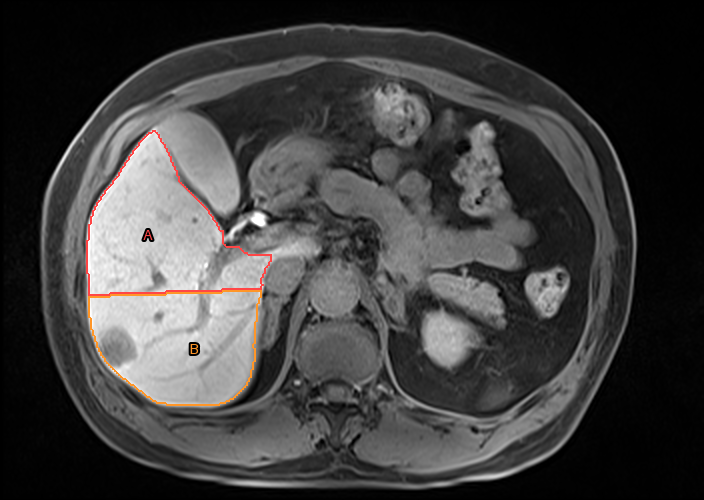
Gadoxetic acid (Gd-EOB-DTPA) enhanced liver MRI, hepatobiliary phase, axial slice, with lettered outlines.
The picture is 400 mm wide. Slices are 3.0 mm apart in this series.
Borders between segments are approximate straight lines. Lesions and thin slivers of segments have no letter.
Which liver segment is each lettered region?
A: Couinaud segment V
B: Couinaud segment VI